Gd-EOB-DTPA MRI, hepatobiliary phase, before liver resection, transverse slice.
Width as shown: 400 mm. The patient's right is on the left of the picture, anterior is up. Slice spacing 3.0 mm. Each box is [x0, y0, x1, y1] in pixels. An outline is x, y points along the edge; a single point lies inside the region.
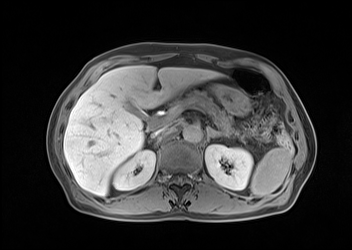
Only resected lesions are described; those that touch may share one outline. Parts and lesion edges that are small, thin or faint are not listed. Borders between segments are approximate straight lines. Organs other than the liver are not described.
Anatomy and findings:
- Segment 3: (173, 79)
- Segment 4: (135, 83)
- Segment 5: (99, 123)
- Segment 6: (93, 174)
This slice passes through no resected lesion.